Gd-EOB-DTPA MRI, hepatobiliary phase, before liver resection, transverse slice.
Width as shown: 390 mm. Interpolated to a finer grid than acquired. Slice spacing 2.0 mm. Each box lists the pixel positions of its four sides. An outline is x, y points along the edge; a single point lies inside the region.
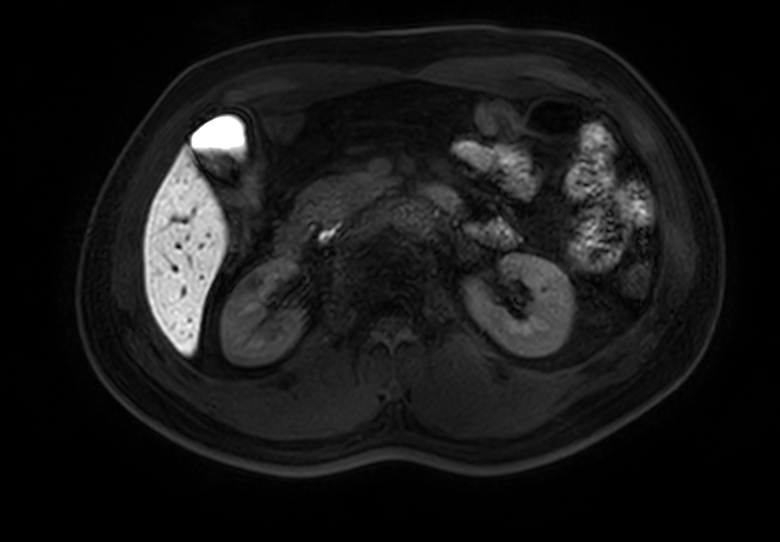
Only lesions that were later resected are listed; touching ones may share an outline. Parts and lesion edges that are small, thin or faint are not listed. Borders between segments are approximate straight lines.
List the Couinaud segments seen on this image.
Segments 5 and 6.
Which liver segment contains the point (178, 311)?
Segment 6.
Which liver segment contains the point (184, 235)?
Segment 5.
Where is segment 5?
left=142, top=150, right=225, bottom=291.